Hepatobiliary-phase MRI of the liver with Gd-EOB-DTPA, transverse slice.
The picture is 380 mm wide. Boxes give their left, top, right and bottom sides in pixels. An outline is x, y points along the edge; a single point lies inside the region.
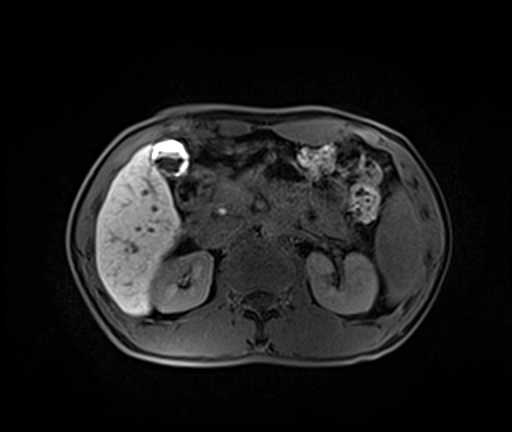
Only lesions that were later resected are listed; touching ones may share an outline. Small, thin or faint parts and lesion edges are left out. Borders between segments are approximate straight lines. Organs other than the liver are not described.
Couinaud segment V lies at (139, 199). Couinaud segment VI lies at (126, 261).
This slice passes through no resected lesion.